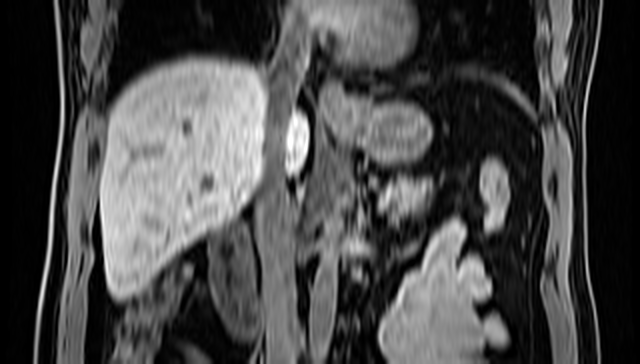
Gd-EOB-DTPA MRI, hepatobiliary phase, before liver resection, coronal reformat.
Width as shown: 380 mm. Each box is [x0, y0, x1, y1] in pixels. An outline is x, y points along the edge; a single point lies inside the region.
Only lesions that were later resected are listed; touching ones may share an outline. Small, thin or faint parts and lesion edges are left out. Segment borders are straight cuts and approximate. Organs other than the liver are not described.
Segment I: outline 291,111 304,111 309,127 307,155 294,176 289,176 284,170 282,160 284,132. Segment V: outline 105,161 255,162 255,185 247,200 231,216 225,216 215,226 207,226 192,242 187,242 163,262 148,282 129,294 130,302 117,302 106,276 100,216 100,183. Segment VIII: outline 180,56 223,56 225,61 242,61 257,72 267,99 261,151 255,161 106,160 108,127 118,97 145,71 160,66 163,61 178,61.